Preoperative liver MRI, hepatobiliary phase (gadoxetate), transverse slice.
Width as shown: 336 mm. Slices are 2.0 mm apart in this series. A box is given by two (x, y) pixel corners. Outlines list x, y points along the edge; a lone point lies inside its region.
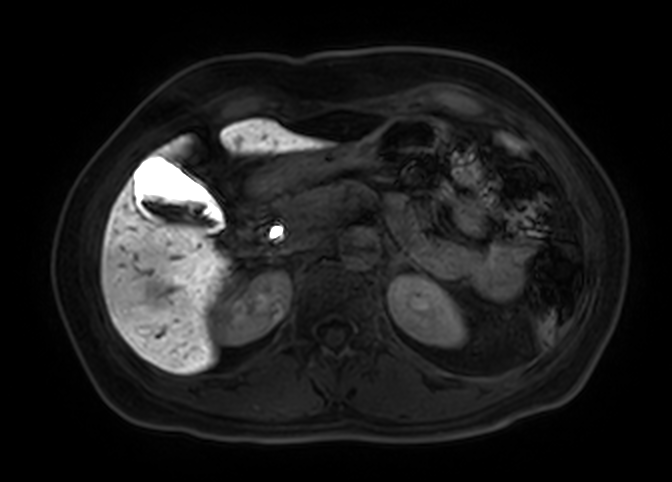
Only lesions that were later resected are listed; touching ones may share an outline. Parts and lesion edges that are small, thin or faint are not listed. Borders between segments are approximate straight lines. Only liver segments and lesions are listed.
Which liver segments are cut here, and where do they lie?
Segment 3 is seen at outline (254, 118) (271, 120) (288, 132) (317, 140) (321, 145) (289, 151) (236, 151) (222, 141) (222, 132) (228, 126). Segment 4 occupies outline (178, 136) (187, 136) (189, 138) (189, 147) (185, 151) (174, 153) (173, 155) (168, 155) (160, 151) (162, 146) (165, 146) (172, 138) (177, 138). Segment 5: outline (128, 182) (135, 211) (146, 224) (201, 230) (227, 267) (221, 273) (104, 279) (106, 230) (118, 194). Segment 6: outline (198, 274) (217, 274) (215, 289) (203, 310) (211, 361) (187, 373) (170, 371) (142, 357) (122, 335) (110, 311) (104, 280). The liver lesion lies at (140, 278)-(171, 309), in segment 6, 16 mm across on this slice, darker than the surrounding parenchyma.